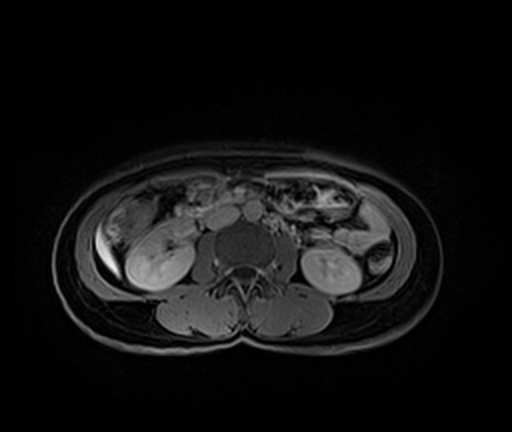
Liver MRI in the hepatobiliary phase after gadoxetic acid, axial image.
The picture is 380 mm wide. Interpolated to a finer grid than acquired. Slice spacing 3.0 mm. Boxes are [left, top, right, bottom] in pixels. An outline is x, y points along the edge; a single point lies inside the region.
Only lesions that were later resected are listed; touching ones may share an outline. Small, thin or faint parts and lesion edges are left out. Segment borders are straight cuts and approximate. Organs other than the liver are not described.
On this slice:
- Segment VI (right posterior section, inferior): outline 106,248 107,248 107,251 109,252 109,255 111,256 111,259 113,260 113,263 115,264 115,269 117,271 114,271 102,259 102,256 100,255 100,252 98,251 98,250 105,250
No lesion that was later resected is cut by this slice.